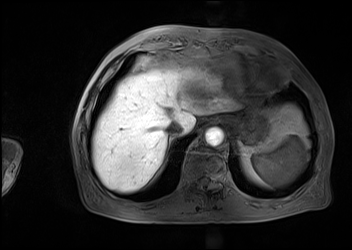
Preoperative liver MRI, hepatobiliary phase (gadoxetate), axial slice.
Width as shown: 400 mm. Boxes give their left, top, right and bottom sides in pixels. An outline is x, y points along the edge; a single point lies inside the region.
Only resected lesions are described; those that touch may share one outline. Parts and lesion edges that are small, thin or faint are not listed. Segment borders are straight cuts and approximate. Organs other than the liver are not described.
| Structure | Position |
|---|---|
| segment I | outline (182, 112) (190, 113) (195, 118) (195, 124) (188, 132) (185, 133) (182, 133) (182, 127) (174, 119) (174, 117) (177, 114) |
| segment II | outline (206, 61) (211, 61) (213, 63) (213, 74) (222, 80) (234, 100) (242, 108) (228, 112) (216, 112) (203, 115) (194, 115) (187, 111) (181, 112) (172, 69) (201, 69) |
| segment IV | outline (156, 69) (171, 69) (172, 71) (180, 111) (173, 117) (172, 120) (167, 118) (120, 84) (132, 76) |
| segment VII | outline (155, 129) (165, 129) (167, 135) (166, 145) (157, 169) (143, 184) (133, 190) (116, 191) (108, 188) (100, 180) (93, 168) (91, 149) (92, 134) |
| segment VIII | outline (119, 84) (171, 121) (167, 127) (94, 133) (100, 115) (109, 103) |
| lesion | outline (191, 82) (200, 82) (209, 85) (214, 89) (215, 95) (205, 108) (198, 108) (187, 94) (186, 87) and outline (206, 61) (211, 61) (211, 62) (213, 63) (213, 64) (214, 65) (214, 70) (213, 71) (213, 73) (204, 72) (203, 71) (202, 71) (202, 67) (203, 66) (204, 63) (206, 62); lying in segment II; 35 mm across on this slice (largest piece); darker than the surrounding parenchyma |